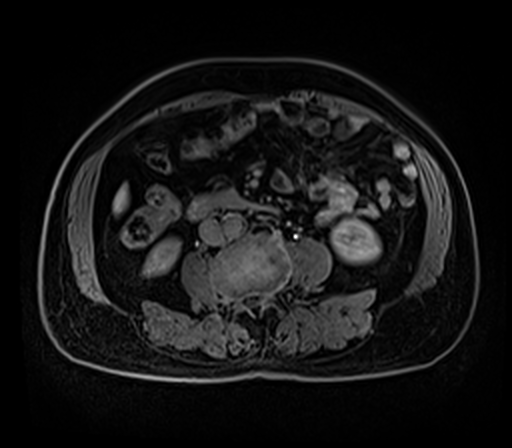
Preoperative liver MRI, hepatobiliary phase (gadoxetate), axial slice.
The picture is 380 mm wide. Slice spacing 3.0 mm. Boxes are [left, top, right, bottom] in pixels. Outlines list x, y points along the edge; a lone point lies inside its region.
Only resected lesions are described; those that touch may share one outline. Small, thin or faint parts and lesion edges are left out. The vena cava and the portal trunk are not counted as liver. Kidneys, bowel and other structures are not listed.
{"liver": "[114, 186, 127, 209]", "right back muscle group (paraspinal)": "[144, 316, 249, 357]", "left back muscle group (paraspinal)": "[276, 308, 371, 351]"}
This slice passes through no resected lesion.